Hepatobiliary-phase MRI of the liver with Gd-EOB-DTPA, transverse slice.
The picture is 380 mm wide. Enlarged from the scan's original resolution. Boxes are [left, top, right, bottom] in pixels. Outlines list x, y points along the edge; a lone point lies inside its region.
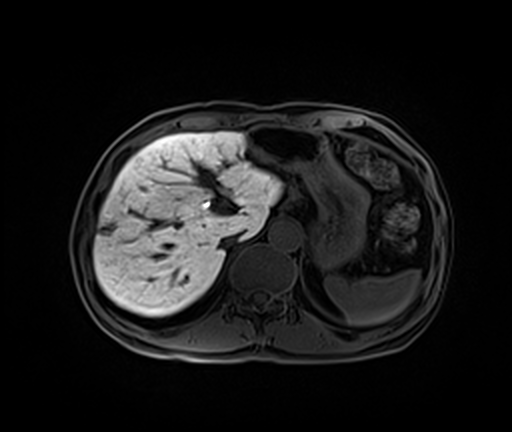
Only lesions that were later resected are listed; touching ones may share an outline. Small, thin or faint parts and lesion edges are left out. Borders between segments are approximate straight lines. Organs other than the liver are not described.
{"segment 1": "[220, 206, 267, 239]", "segment 3": "[204, 132, 279, 207]", "segment 4": "outline 174,134 203,134 209,167 198,165 195,168 197,185 209,192 209,199 205,200 203,207 148,185 122,171 128,160 142,148", "segment 7": "[94, 242, 225, 315]", "segment 8": "outline 120,172 125,172 148,186 163,190 176,198 199,206 212,216 217,216 221,220 225,235 219,241 182,243 153,249 94,251 100,212", "hepatic lesion": "[96, 220, 117, 237]; located in segment 8; longest diameter 19 mm here; darker than the surrounding parenchyma"}